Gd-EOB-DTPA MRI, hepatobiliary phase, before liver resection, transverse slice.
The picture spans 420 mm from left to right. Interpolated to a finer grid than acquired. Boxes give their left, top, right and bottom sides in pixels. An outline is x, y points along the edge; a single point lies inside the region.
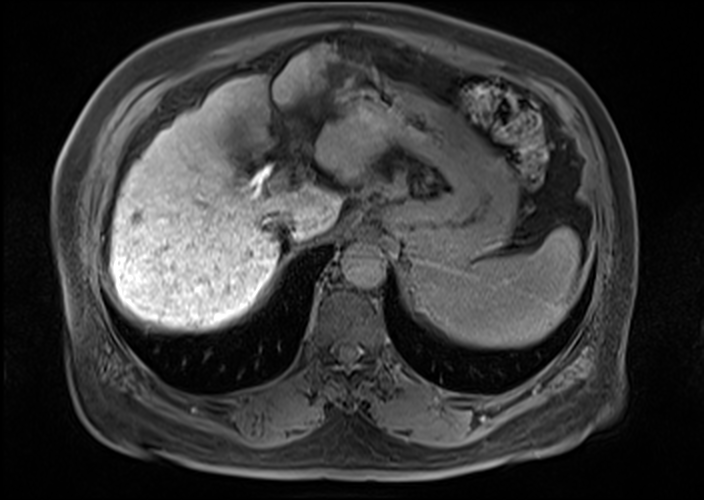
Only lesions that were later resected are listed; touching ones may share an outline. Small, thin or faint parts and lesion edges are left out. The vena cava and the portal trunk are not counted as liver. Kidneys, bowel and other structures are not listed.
Liver: outline (240, 76) (269, 76) (269, 117) (265, 139) (234, 133) (227, 140) (229, 185) (262, 204) (302, 186) (321, 188) (341, 198) (337, 221) (313, 239) (296, 239) (292, 216) (268, 211) (259, 218) (259, 229) (277, 242) (277, 257) (247, 311) (207, 329) (148, 321) (122, 305) (110, 277) (112, 214) (124, 178) (180, 114) (195, 112) (214, 90) and outline (316, 44) (323, 44) (327, 56) (325, 89) (317, 95) (302, 95) (293, 105) (278, 109) (272, 97) (276, 76) (292, 58) and outline (342, 116) (383, 138) (359, 164) (359, 171) (349, 177) (338, 177) (337, 173) (314, 159) (316, 140) (324, 126). The spleen occupies outline (556, 232) (575, 236) (577, 261) (557, 321) (552, 321) (537, 339) (519, 343) (462, 339) (436, 319) (418, 295) (416, 278) (422, 274) (471, 272) (474, 266) (497, 262) (498, 258) (535, 254).
No resected lesion lies on this slice.